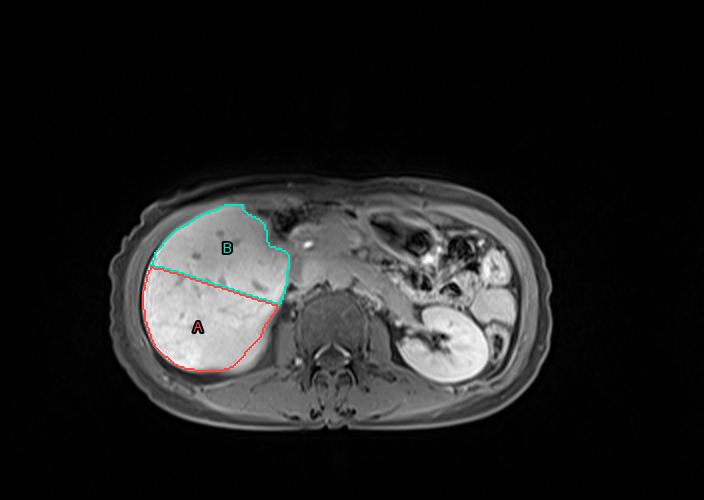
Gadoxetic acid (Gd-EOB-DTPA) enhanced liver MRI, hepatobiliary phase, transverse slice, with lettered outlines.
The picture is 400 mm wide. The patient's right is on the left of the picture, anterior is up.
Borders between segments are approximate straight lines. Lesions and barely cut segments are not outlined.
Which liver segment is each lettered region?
A: segment VI
B: segment V